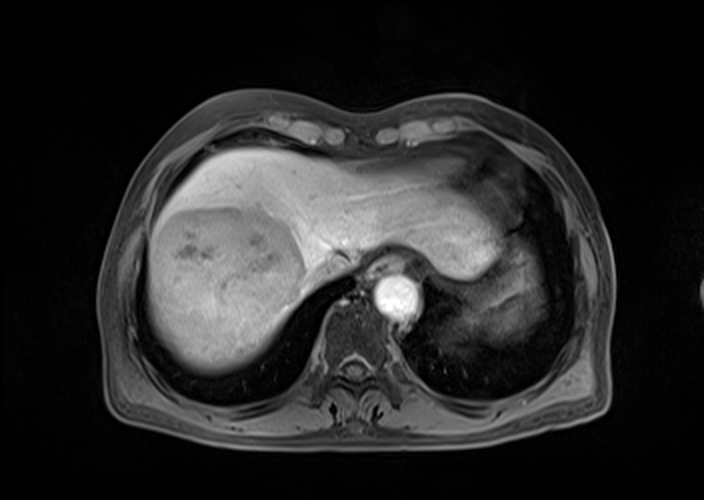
Preoperative liver MRI, hepatobiliary phase (gadoxetate), axial image.
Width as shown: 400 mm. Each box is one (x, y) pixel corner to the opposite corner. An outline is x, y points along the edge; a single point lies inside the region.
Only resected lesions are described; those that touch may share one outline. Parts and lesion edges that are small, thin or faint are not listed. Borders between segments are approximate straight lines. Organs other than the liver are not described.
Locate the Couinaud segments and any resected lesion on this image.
Segment II occupies outline 380,176 409,178 465,202 491,228 495,245 499,246 495,259 473,275 456,277 442,271 421,249 409,243 382,241 371,247 354,247. Segment IV: outline 234,150 291,152 310,160 331,162 364,178 379,176 355,245 351,249 330,249 216,159 216,156. Segment VII is seen at outline 306,282 311,282 311,287 305,295 283,316 267,341 241,363 219,369 196,367 178,355 156,325 160,320. Segment VIII is seen at outline 212,158 323,242 329,253 313,270 311,281 156,321 150,307 148,279 148,250 154,230 176,192. The liver lesion occupies outline 224,206 259,208 283,220 291,230 307,275 299,284 297,299 281,306 269,331 247,359 233,365 200,367 178,353 152,315 148,250 154,234 178,210, located in segment VIII, partly also segment VII, measuring 97 mm on this slice.